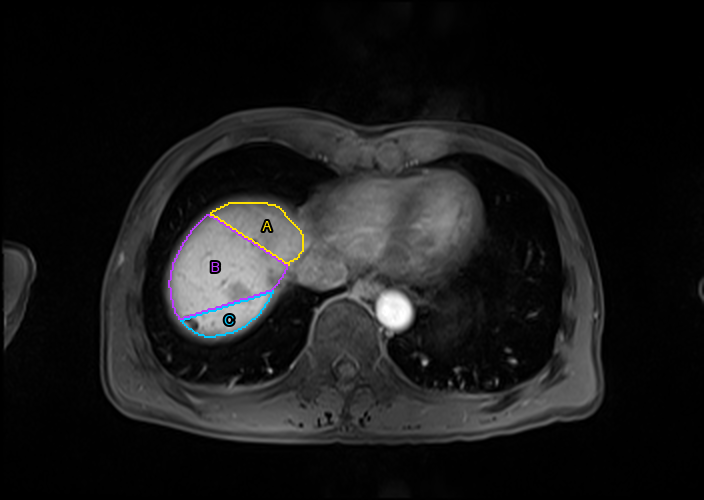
Gadoxetic acid (Gd-EOB-DTPA) enhanced liver MRI, hepatobiliary phase, axial slice, with lettered outlines.
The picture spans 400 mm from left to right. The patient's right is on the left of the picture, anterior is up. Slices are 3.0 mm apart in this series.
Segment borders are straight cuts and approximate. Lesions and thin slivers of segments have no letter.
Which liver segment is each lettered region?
A: segment IV
B: segment VIII
C: segment VII